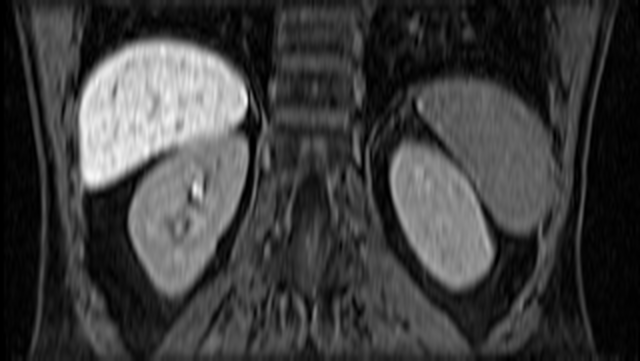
Liver MRI in the hepatobiliary phase after gadoxetic acid, coronal reconstruction from the axial series.
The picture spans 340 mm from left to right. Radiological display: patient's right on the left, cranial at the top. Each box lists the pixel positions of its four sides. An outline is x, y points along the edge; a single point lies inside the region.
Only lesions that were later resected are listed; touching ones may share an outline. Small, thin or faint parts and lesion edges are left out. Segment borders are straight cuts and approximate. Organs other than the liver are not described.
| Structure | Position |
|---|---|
| segment VI | (112, 143) |
| segment VII | (159, 76) |
This slice passes through no resected lesion.